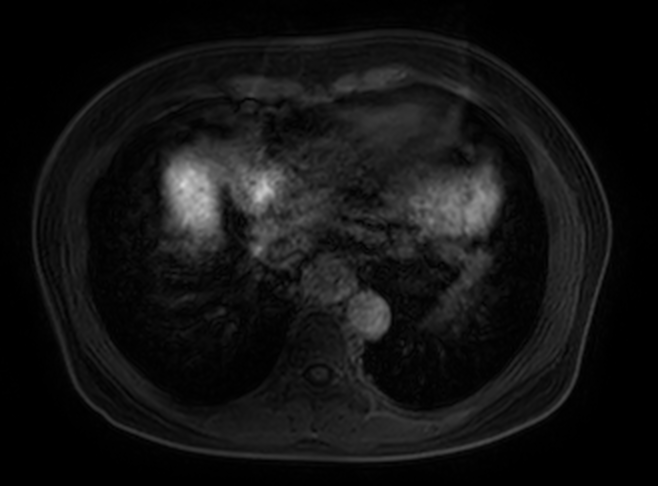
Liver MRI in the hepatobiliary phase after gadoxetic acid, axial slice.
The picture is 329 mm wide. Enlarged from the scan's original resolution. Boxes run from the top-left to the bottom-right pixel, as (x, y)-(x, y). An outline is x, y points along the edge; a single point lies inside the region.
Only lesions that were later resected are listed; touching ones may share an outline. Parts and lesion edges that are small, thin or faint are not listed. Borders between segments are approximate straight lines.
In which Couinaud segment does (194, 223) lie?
Segment VIII (right anterior section, superior).
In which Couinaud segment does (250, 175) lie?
Segment IV (left medial section).
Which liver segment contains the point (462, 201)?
Segment II (left lateral section, superior).
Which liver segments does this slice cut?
Segments II, IV and VIII.